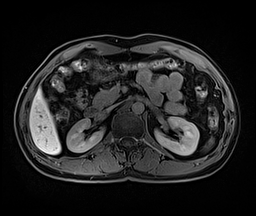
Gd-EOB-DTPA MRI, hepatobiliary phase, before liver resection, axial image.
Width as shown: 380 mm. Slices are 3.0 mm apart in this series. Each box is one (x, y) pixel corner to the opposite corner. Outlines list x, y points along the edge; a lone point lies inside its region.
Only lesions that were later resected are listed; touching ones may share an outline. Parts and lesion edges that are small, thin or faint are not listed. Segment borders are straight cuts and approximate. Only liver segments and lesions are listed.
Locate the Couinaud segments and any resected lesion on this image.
Segment V: outline 39,89 40,90 42,98 45,102 48,112 51,116 54,129 32,135 30,128 30,112 34,97. Segment VI occupies outline 54,130 55,130 57,139 59,142 60,150 57,153 52,154 40,149 34,142 32,136.